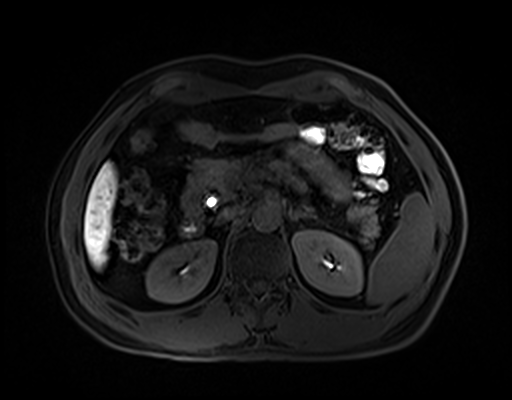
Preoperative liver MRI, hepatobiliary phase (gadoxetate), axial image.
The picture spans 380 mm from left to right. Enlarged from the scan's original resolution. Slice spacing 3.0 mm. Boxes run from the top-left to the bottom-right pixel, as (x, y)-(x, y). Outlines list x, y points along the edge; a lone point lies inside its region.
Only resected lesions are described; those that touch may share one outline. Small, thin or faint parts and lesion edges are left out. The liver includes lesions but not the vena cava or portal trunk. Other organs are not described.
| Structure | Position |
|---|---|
| liver | (86, 164)-(115, 267) |
| spleen | (366, 192)-(429, 303) |
| right paraspinal musculature | (142, 304)-(259, 347) |
| left paraspinal musculature | (266, 302)-(379, 347) |